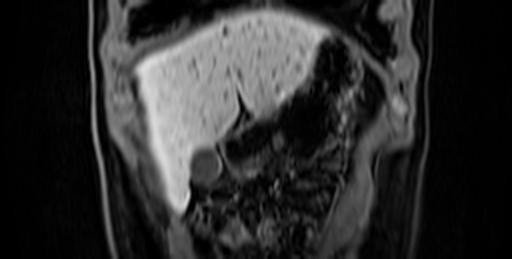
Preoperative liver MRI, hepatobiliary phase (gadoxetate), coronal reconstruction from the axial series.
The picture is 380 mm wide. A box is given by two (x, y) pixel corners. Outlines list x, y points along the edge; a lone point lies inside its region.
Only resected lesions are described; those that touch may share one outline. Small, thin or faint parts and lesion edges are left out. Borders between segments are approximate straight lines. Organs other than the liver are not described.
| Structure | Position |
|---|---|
| segment 2 | outline (243, 8) (282, 8) (292, 16) (302, 16) (304, 20) (320, 24) (322, 28) (327, 29) (327, 35) (319, 41) (311, 60) (239, 60) (234, 16) |
| segment 3 | outline (240, 61) (311, 61) (311, 67) (305, 79) (283, 98) (277, 108) (273, 108) (265, 116) (254, 116) (246, 108) (240, 95) |
| segment 4 | outline (225, 16) (233, 16) (235, 21) (239, 61) (237, 116) (222, 137) (212, 145) (194, 149) (189, 157) (174, 91) (184, 67) (182, 57) (186, 51) (186, 37) |
| segment 5 | outline (148, 109) (177, 109) (179, 114) (183, 144) (189, 158) (187, 197) (179, 209) (174, 209) (166, 197) (162, 171) (154, 156) (150, 140) |
| segment 8 | outline (181, 40) (185, 40) (185, 51) (181, 57) (183, 67) (177, 87) (173, 90) (177, 108) (148, 108) (140, 91) (136, 69) (152, 53) (158, 53) (160, 49) (170, 49) |
This slice passes through no resected lesion.